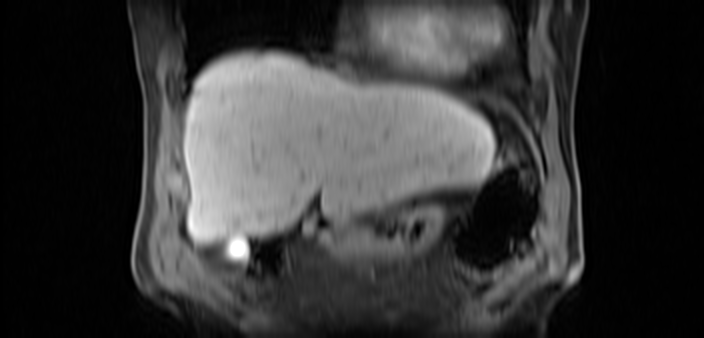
Gd-EOB-DTPA MRI, hepatobiliary phase, before liver resection, coronal reformat.
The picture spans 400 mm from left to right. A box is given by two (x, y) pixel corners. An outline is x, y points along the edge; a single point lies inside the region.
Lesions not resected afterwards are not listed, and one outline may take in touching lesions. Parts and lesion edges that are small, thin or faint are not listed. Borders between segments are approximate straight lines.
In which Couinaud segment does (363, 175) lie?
Segment 3.
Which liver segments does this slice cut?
Segments 2, 3, 4, 5 and 8.
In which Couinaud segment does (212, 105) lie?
Segment 8.
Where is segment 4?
Outline (250, 48) (294, 53) (309, 69) (383, 88) (355, 117) (321, 189) (290, 231) (217, 237) (196, 225) (196, 170) (216, 162) (220, 138) (238, 114) (234, 91) (226, 88) (226, 53).